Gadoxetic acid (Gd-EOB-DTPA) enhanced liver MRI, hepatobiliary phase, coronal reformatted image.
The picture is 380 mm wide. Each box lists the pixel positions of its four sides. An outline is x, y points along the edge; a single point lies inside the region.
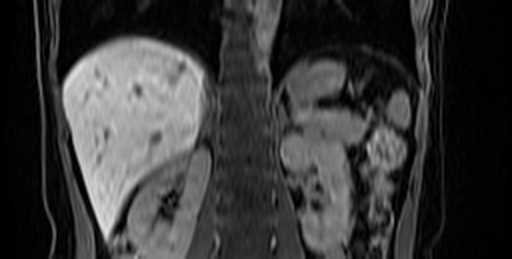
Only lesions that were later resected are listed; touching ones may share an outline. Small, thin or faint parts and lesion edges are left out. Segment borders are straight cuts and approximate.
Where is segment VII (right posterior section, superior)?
Outline (142, 40) (158, 40) (161, 45) (179, 49) (197, 65) (201, 74) (199, 108) (90, 108) (91, 105) (121, 105) (123, 101) (136, 97) (142, 91) (146, 83) (142, 63).
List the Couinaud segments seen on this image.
Segments VI, VII and VIII.
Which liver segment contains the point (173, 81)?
Segment VII (right posterior section, superior).
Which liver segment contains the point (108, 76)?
Segment VIII (right anterior section, superior).
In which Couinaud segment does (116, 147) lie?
Segment VI (right posterior section, inferior).